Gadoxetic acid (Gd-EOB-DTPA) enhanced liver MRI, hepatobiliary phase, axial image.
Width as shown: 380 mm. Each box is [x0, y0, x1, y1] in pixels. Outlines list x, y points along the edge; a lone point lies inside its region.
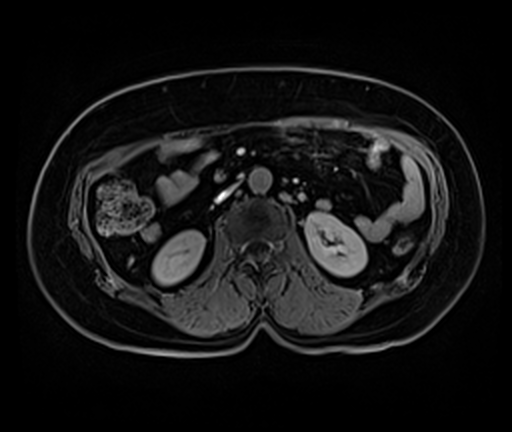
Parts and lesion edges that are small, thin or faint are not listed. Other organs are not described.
The right back muscle group (paraspinal) lies at outline 226,272 235,272 238,276 243,276 253,286 253,301 247,304 249,319 245,323 217,333 194,333 172,321 170,314 164,311 164,296 177,298 196,290 203,290 212,280 223,278. The left back muscle group (paraspinal) lies at outline 290,276 302,282 307,276 320,286 353,292 359,300 355,315 329,333 302,331 299,327 280,323 268,299 266,284 283,278 283,289 287,290.